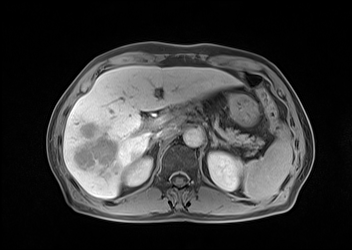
Gadoxetic acid (Gd-EOB-DTPA) enhanced liver MRI, hepatobiliary phase, transverse slice.
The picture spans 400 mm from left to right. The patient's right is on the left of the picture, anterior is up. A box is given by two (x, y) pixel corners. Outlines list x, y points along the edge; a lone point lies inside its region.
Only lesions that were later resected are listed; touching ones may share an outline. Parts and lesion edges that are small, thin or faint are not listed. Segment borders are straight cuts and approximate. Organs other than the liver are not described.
{"Couinaud segment III": "outline (170, 67) (213, 68) (231, 75) (242, 84) (220, 87) (184, 101) (164, 105) (165, 91) (163, 88) (163, 69)", "Couinaud segment IV": "outline (128, 66) (149, 66) (162, 69) (162, 86) (155, 88) (153, 94) (158, 99) (163, 99) (163, 106) (150, 110) (141, 109) (139, 113) (96, 81) (102, 74) (108, 71)", "Couinaud segment V": "outline (95, 82) (139, 114) (139, 126) (148, 133) (147, 142) (66, 163) (63, 150) (67, 120) (76, 102) (93, 87)", "Couinaud segment VI": "outline (146, 143) (147, 143) (142, 153) (131, 161) (121, 172) (116, 195) (109, 199) (103, 199) (89, 193) (66, 165) (66, 164) (76, 161)", "liver lesion": "outline (89, 122) (94, 123) (102, 135) (116, 144) (115, 158) (119, 167) (117, 173) (101, 176) (95, 172) (82, 170) (74, 163) (73, 155) (83, 144) (80, 128); in Couinaud segments V and VI; 68 mm across on this slice"}